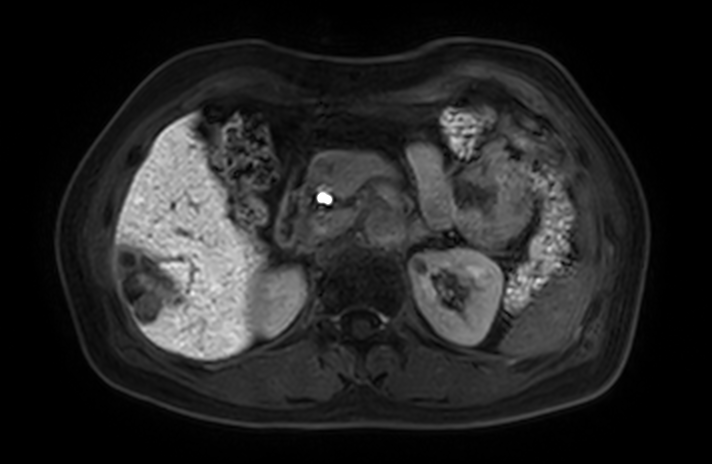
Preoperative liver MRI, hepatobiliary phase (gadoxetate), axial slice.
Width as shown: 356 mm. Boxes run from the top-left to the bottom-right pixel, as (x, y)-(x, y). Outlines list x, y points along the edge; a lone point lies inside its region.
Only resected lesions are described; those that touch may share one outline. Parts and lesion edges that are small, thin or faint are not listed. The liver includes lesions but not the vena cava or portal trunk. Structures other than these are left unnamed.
{"liver": "outline (178, 120) (189, 122) (205, 165) (223, 192) (225, 217) (245, 236) (255, 258) (255, 269) (245, 292) (247, 343) (229, 355) (213, 359) (184, 355) (150, 339) (134, 323) (116, 277) (116, 228) (122, 206) (156, 138)", "spleen": "outline (580, 264) (589, 266) (589, 293) (585, 294) (583, 311) (573, 320) (571, 331) (549, 351) (506, 351) (506, 336) (512, 331) (514, 320) (538, 296) (543, 296) (556, 278) (565, 276) (568, 270) (577, 270) and outline (578, 186) (589, 188) (595, 194) (595, 201) (597, 202) (597, 239) (595, 240) (595, 245) (591, 247) (582, 247) (580, 243) (582, 206) (580, 205) (580, 196) (578, 195)", "right paraspinal muscle group": "outline (304, 342) (317, 344) (326, 370) (330, 352) (345, 358) (344, 352) (351, 350) (357, 373) (348, 377) (338, 371) (341, 385) (325, 399) (289, 395) (283, 401) (250, 399) (214, 383) (214, 378) (285, 356)", "left paraspinal muscle group": "outline (422, 346) (435, 348) (448, 362) (476, 368) (509, 364) (521, 375) (491, 393) (450, 397) (400, 395) (388, 383) (389, 369) (374, 371) (378, 350) (397, 352) (405, 366)", "hepatic lesion": "outline (120, 244) (135, 246) (159, 264) (170, 278) (175, 278) (183, 292) (183, 303) (168, 307) (164, 301) (157, 317) (151, 323) (142, 323) (126, 299) (118, 271); longest diameter 43 mm here; hypointense relative to the liver"}